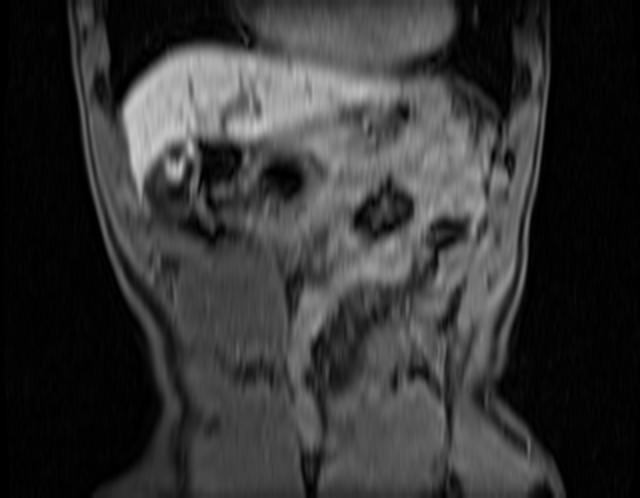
Liver MRI in the hepatobiliary phase after gadoxetic acid, coronal reconstruction from the axial series.
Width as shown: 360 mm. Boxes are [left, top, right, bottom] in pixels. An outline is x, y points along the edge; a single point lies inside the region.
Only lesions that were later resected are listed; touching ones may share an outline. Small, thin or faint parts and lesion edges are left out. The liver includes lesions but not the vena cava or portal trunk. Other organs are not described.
{"liver": "outline 197,44 240,50 243,56 306,56 309,62 376,68 397,98 355,105 338,117 317,117 276,142 259,142 256,136 252,142 231,142 228,136 169,142 143,175 140,191 120,122 126,88 153,62 184,56"}
No lesion that was later resected is cut by this slice.